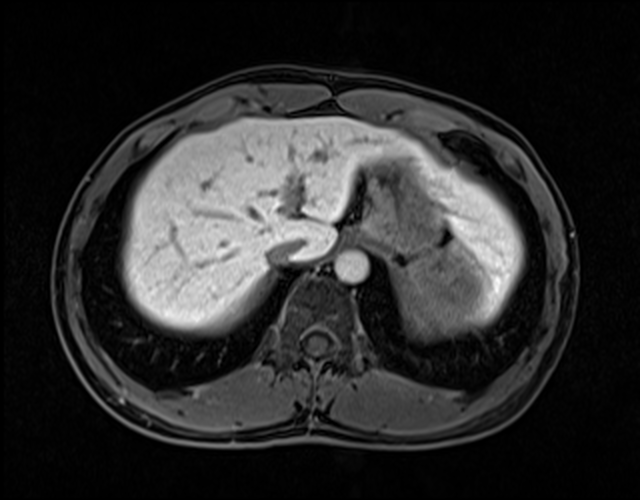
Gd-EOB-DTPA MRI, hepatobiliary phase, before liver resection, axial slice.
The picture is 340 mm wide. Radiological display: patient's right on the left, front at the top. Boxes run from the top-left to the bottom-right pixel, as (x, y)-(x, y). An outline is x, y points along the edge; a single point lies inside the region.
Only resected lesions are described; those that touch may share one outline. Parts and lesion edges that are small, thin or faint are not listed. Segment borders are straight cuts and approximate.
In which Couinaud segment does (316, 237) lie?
Couinaud segment I.
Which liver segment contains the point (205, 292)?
Couinaud segment VII.
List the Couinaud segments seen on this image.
Couinaud segments I, II, IV, VII and VIII.
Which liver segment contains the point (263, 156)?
Couinaud segment IV.